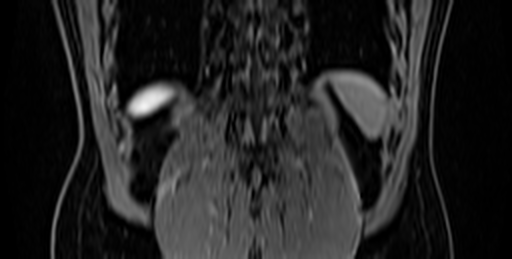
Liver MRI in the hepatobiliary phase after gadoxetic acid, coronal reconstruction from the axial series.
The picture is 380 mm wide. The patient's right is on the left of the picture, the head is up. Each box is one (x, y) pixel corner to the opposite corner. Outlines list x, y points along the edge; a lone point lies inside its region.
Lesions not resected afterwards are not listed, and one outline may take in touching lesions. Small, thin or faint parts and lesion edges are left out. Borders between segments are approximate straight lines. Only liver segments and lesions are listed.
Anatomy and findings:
- Segment VI: outline 135,101 159,101 159,104 155,104 147,112 134,112 132,106
- Segment VII: outline 149,89 162,89 165,94 163,99 162,100 138,100 138,98 143,93 146,93
No resected lesion lies on this slice.